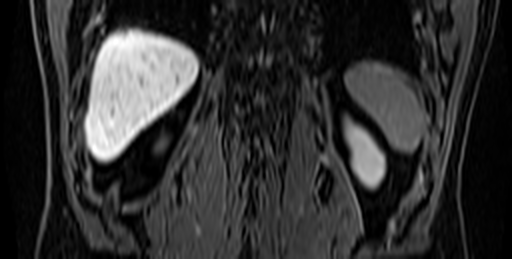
Gd-EOB-DTPA MRI, hepatobiliary phase, before liver resection, coronal reformatted image.
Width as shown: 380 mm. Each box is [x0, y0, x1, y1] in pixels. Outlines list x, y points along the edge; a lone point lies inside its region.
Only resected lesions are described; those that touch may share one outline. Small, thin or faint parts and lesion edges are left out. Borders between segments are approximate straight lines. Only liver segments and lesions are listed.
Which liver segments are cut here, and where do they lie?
S6 lies at (120, 107). S7 lies at (126, 54).
No lesion that was later resected is cut by this slice.